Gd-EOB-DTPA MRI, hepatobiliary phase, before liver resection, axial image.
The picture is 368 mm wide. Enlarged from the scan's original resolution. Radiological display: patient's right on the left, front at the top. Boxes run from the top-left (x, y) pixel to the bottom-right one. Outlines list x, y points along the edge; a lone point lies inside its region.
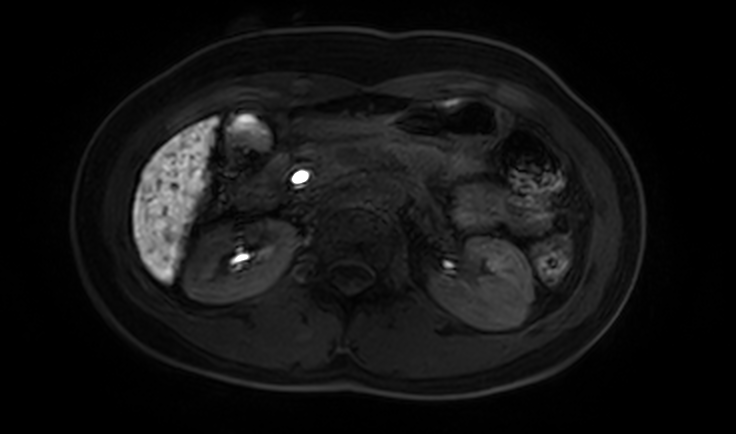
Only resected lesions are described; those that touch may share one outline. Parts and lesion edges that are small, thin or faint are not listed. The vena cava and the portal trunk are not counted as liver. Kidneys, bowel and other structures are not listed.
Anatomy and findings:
- Liver: outline 210,118 219,121 211,134 207,163 185,206 189,208 187,217 171,260 173,281 164,281 148,271 134,247 132,198 154,152 176,134
- Right back muscle group (paraspinal): (194, 290) to (341, 365)
- Left back muscle group (paraspinal): (352, 302) to (507, 371)